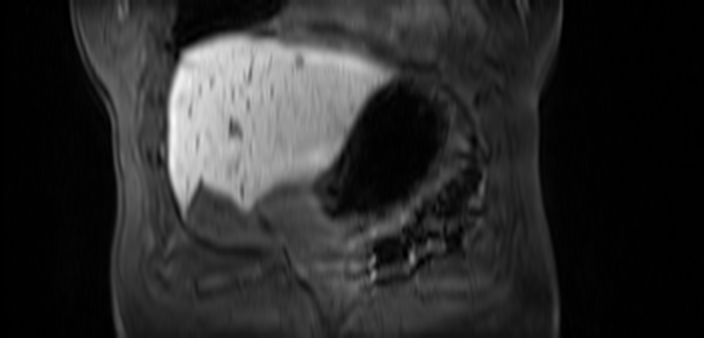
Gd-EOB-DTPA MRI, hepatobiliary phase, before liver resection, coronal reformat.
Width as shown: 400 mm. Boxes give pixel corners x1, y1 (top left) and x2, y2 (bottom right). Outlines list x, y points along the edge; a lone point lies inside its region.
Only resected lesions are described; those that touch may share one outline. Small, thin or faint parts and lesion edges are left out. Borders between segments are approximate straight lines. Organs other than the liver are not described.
Segment II lies at x1=262 y1=48 x2=391 y2=94. Segment III lies at outline 262,95 365,95 365,98 328,173 313,173 308,184 287,184 284,179 276,189 267,191 264,200 255,200 252,210 241,210 228,194 210,194 210,191 266,188 266,107. Segment IV is seen at outline 217,37 264,37 267,42 280,42 287,48 275,72 267,75 261,91 265,107 265,184 170,183 168,96 172,93 172,80 178,72 180,59 195,42 214,42. Segment V: x1=172 y1=185 x2=197 y2=210.